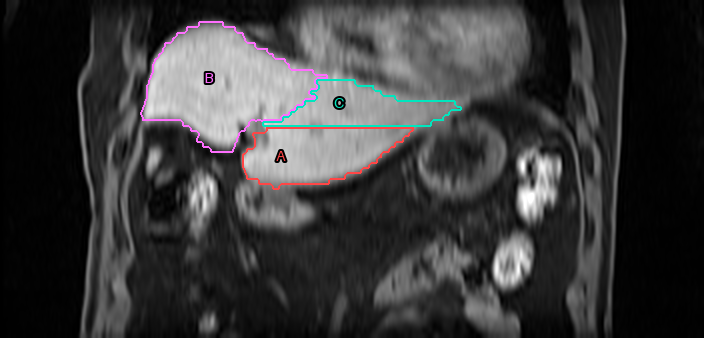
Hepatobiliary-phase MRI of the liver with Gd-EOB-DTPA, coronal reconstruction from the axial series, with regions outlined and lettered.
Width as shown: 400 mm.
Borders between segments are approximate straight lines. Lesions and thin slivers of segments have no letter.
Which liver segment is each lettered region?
A: S3
B: S4
C: S2